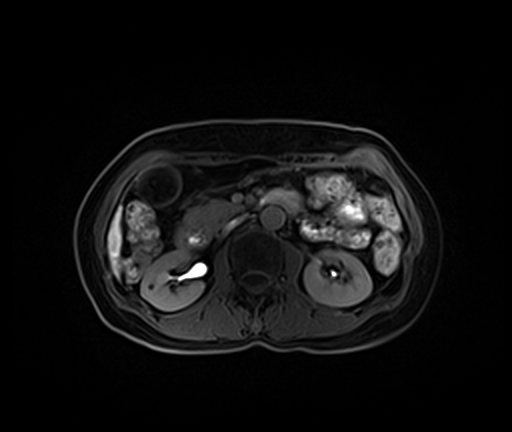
Gadoxetic acid (Gd-EOB-DTPA) enhanced liver MRI, hepatobiliary phase, axial image.
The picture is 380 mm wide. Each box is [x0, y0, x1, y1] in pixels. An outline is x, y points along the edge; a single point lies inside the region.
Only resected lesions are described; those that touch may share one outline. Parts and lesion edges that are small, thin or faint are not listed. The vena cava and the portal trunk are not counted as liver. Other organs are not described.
{"liver": "[108, 220, 121, 269]", "right back muscle group (paraspinal)": "[158, 298, 249, 339]", "left back muscle group (paraspinal)": "[262, 300, 355, 339]"}